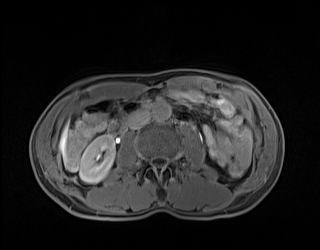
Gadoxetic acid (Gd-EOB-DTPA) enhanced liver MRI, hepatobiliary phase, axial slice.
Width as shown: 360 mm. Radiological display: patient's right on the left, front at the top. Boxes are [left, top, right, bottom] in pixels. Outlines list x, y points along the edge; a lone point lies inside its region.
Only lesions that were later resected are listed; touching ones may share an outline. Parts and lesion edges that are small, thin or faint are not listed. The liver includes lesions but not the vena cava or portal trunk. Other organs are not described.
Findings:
- Liver: outline 68,124 68,134 67,135 66,139 65,140 65,152 64,153 64,156 63,156 62,151 60,150 60,149 59,148 59,144 60,143 60,140 61,139 62,135 63,134 64,127
- Right paraspinal muscle group (erector spinae): [87, 177, 156, 210]
- Left paraspinal muscle group (erector spinae): [167, 177, 231, 208]
This slice passes through no resected lesion.